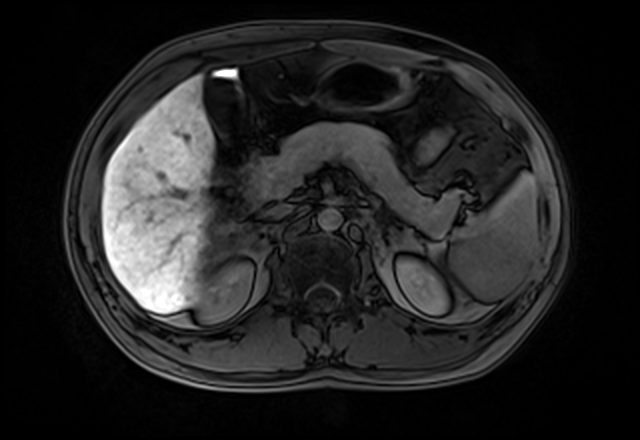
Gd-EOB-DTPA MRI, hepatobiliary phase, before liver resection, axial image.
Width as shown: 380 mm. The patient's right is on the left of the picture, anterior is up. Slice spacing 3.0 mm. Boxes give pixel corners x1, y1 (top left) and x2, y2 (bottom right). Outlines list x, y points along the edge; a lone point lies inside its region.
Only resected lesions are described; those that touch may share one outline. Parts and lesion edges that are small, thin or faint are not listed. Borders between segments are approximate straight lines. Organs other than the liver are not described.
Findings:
- Couinaud segment V: (173, 144)
- Couinaud segment VI: (152, 232)
This slice passes through no resected lesion.